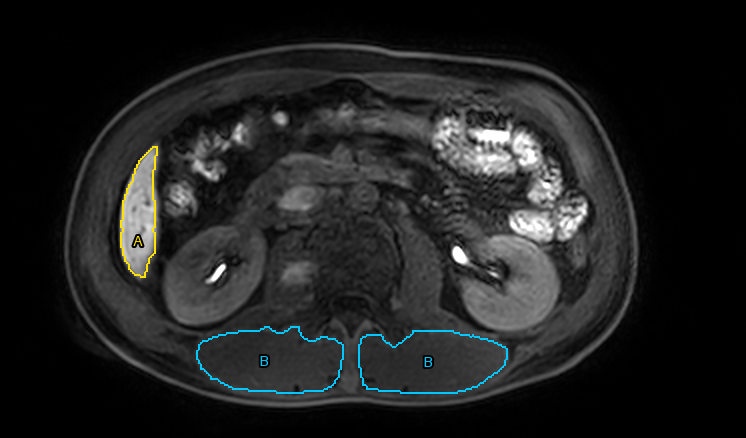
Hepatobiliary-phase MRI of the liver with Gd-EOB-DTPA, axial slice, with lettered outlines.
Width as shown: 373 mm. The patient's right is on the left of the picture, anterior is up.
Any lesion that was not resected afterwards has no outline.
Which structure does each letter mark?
A: liver
B: back muscle group (paraspinal)